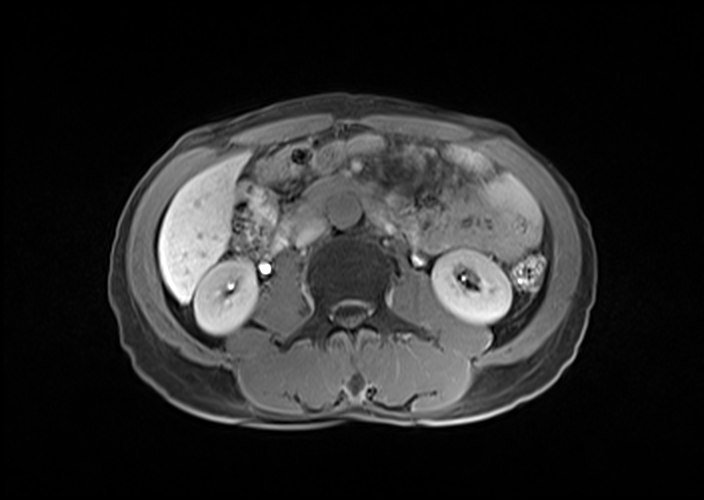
Hepatobiliary-phase MRI of the liver with Gd-EOB-DTPA, axial slice.
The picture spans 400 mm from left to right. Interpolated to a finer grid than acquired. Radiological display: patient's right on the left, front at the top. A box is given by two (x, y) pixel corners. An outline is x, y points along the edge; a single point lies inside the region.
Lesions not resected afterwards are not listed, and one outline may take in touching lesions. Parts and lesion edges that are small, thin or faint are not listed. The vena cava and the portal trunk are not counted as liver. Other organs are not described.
The liver is seen at outline (244, 150) (249, 150) (249, 157) (233, 184) (233, 211) (227, 243) (217, 261) (195, 284) (189, 303) (182, 305) (164, 285) (158, 263) (162, 222) (174, 196) (184, 184). The right paraspinal musculature lies at (238, 342)-(349, 409). Left paraspinal musculature: (362, 334)-(469, 407).
No resected lesion lies on this slice.